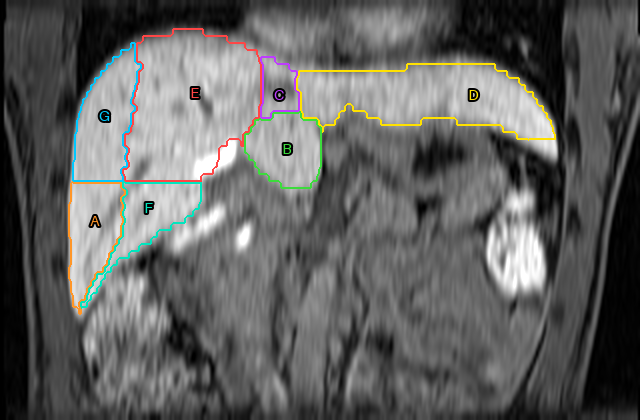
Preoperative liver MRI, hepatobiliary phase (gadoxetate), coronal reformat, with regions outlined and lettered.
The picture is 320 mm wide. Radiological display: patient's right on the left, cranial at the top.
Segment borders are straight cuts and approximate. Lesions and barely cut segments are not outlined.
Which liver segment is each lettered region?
A: S6
B: S1
C: S4
D: S2
E: S8
F: S5
G: S7